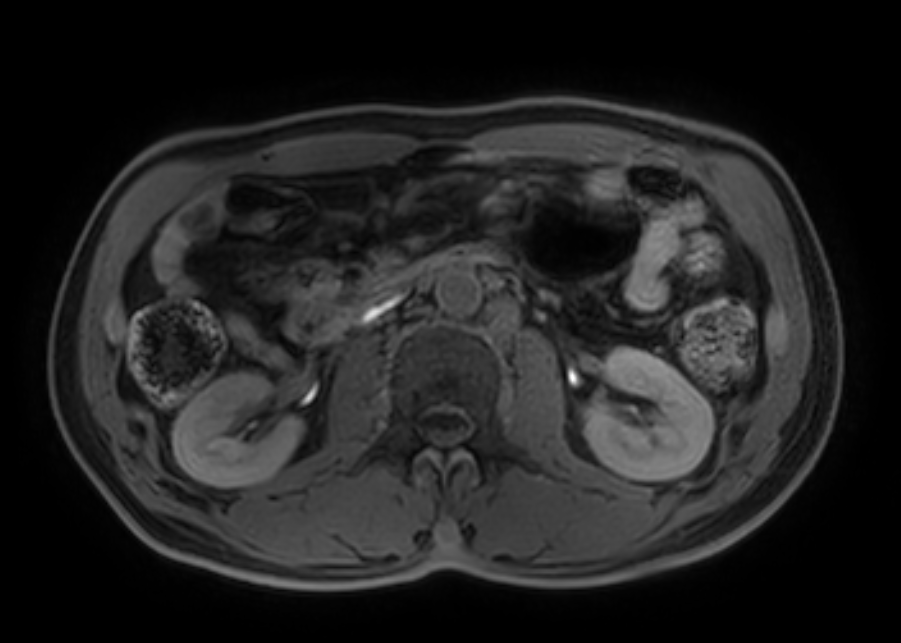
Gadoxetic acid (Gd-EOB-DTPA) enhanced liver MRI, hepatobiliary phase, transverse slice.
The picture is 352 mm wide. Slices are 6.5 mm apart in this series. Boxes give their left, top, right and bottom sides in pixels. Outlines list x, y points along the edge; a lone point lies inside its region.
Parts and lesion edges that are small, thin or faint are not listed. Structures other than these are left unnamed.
The right paraspinal muscle group (erector spinae) lies at left=230, top=467, right=437, bottom=561. The left paraspinal muscle group (erector spinae) lies at left=458, top=468, right=655, bottom=556.